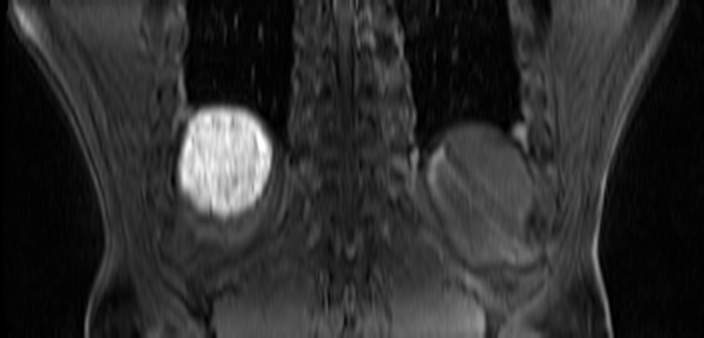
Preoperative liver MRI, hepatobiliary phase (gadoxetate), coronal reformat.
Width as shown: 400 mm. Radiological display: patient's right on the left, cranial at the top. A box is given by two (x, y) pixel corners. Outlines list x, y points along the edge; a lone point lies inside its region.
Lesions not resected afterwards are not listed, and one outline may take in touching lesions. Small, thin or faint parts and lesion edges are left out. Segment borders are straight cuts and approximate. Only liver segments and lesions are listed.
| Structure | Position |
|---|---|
| segment VI | (176, 147)-(273, 221) |
| segment VII | (184, 106)-(269, 147) |
No lesion that was later resected is cut by this slice.